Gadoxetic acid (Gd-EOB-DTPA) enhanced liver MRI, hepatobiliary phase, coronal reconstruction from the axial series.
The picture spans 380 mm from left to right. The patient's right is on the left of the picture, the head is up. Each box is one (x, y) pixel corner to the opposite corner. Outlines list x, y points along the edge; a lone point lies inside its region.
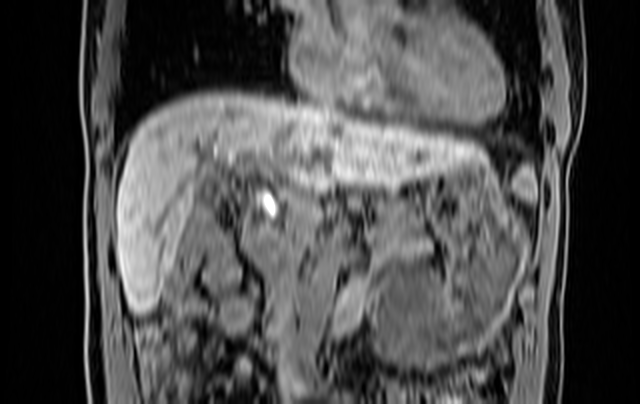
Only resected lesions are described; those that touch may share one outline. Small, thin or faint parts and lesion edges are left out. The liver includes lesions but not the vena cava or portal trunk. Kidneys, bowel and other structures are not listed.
The liver is seen at outline 189,96 316,106 347,121 418,121 476,141 487,160 450,161 446,171 398,191 333,186 324,196 305,196 302,186 290,185 288,167 299,161 210,166 191,183 193,210 155,306 135,317 116,251 126,147 155,111. Spleen: outline 519,172 529,173 533,183 532,196 519,196 518,193 514,190 514,178 518,175.
No resected lesion lies on this slice.